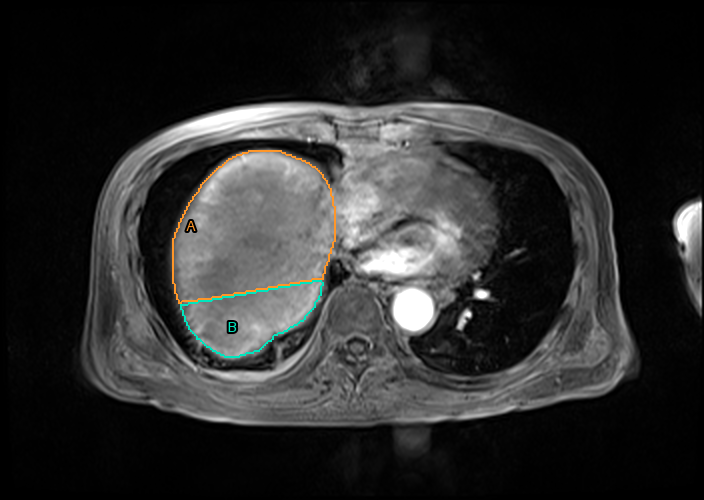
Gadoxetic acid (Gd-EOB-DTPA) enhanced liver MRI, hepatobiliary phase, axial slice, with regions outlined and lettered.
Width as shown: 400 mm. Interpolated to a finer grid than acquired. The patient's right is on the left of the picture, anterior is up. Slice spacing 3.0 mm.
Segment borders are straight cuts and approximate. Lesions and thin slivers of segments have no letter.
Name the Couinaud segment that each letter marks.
A: S8
B: S7